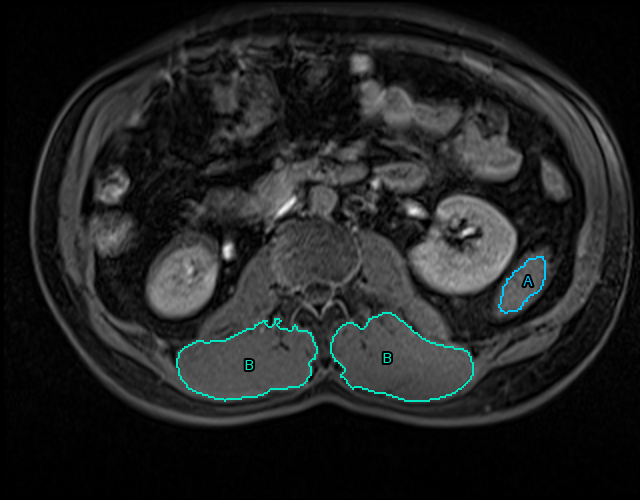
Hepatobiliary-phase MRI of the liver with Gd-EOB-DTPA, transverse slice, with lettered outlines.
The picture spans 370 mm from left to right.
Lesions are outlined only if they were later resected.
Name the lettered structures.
A: spleen
B: paraspinal musculature